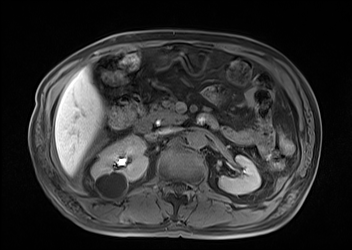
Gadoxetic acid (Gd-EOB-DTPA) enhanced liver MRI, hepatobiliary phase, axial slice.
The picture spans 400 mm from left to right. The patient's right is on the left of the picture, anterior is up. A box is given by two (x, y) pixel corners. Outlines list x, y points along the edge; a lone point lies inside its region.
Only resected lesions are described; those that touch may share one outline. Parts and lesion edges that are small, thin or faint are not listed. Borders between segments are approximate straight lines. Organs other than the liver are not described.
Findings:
- Segment V: outline (84, 69) (87, 71) (89, 81) (96, 91) (101, 104) (101, 116) (97, 124) (97, 128) (91, 140) (55, 140) (55, 125) (61, 100) (70, 83) (78, 73)
- Segment VI: outline (56, 141) (91, 141) (79, 160) (75, 170) (71, 174) (66, 171) (61, 163)
No lesion that was later resected is cut by this slice.